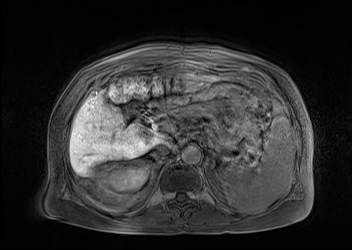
Gadoxetic acid (Gd-EOB-DTPA) enhanced liver MRI, hepatobiliary phase, axial image.
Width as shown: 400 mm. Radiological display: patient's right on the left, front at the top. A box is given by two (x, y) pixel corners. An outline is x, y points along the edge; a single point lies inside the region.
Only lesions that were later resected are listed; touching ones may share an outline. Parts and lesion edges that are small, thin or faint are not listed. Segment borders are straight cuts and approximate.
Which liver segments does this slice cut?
Couinaud segments V and VI.
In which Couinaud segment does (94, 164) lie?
Couinaud segment VI.
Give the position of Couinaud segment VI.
Outline (138, 149) (149, 150) (131, 159) (110, 161) (107, 166) (107, 170) (113, 176) (116, 185) (115, 192) (121, 195) (114, 203) (107, 203) (100, 198) (94, 188) (94, 182) (88, 176) (76, 174) (70, 160) (70, 152).